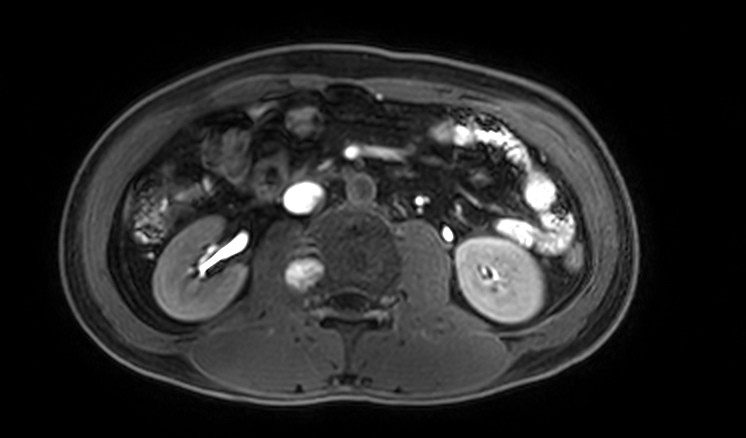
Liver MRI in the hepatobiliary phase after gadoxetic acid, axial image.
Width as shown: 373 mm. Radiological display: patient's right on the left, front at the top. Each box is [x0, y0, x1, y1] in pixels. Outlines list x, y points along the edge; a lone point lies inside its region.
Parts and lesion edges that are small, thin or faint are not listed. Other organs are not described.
The right paraspinal muscle group is seen at [196, 298, 341, 393]. The left paraspinal muscle group lies at [352, 300, 505, 393].